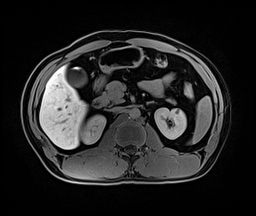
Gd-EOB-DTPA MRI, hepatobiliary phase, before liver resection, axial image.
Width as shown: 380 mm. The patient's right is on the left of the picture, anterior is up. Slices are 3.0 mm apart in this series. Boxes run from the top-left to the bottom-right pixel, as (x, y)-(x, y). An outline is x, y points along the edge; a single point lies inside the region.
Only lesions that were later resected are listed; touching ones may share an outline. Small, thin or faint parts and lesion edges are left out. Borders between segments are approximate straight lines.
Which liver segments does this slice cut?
S5 and S6.
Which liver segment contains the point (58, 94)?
S5.
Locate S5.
Outline (61, 67) (64, 67) (64, 78) (66, 82) (76, 92) (78, 98) (84, 103) (85, 108) (41, 109) (42, 99) (46, 85) (53, 74).